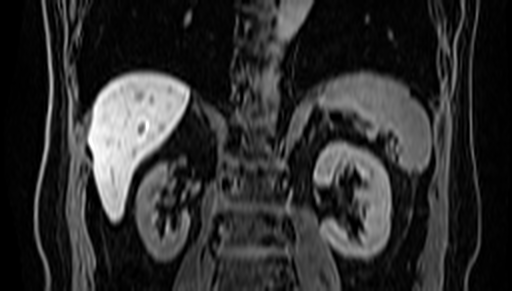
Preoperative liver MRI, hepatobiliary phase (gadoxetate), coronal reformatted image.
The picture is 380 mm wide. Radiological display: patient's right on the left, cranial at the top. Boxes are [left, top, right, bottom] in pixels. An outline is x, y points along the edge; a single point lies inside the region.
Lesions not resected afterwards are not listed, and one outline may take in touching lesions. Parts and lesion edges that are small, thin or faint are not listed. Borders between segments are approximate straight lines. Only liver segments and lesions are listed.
Segment VI lies at outline 94,109 183,109 179,120 167,136 137,162 129,179 123,213 115,221 106,213 94,176 94,154 88,140. Segment VII is seen at outline 124,73 165,73 167,77 173,77 175,81 187,86 187,103 183,108 94,108 102,90.
No lesion that was later resected is cut by this slice.